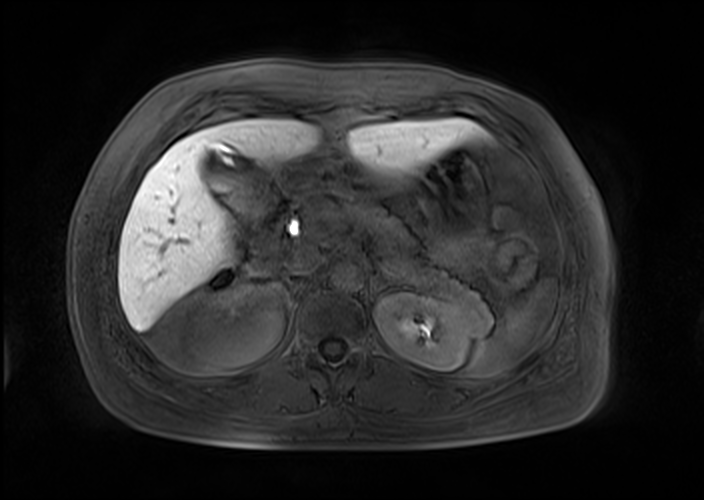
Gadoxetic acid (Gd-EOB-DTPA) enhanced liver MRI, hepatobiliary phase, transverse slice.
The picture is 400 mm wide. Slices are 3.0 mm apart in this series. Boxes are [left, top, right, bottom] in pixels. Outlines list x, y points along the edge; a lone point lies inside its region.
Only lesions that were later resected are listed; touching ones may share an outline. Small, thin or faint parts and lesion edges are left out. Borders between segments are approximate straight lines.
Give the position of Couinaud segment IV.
[194, 120, 317, 157].
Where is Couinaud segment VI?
[118, 214, 235, 371].
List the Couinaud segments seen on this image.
Couinaud segments III, IV, V and VI.
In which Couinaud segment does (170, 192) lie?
Couinaud segment V.
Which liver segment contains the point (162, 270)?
Couinaud segment VI.
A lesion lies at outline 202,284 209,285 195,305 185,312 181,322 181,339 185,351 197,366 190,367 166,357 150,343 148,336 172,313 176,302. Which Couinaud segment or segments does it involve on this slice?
Couinaud segment VI.